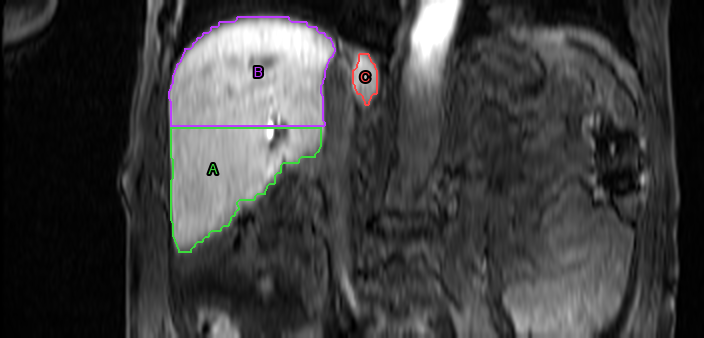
Gadoxetic acid (Gd-EOB-DTPA) enhanced liver MRI, hepatobiliary phase, coronal reformat, with regions outlined and lettered.
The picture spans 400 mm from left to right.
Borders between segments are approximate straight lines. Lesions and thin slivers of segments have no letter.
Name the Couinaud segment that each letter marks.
A: segment VI
B: segment VII
C: segment I